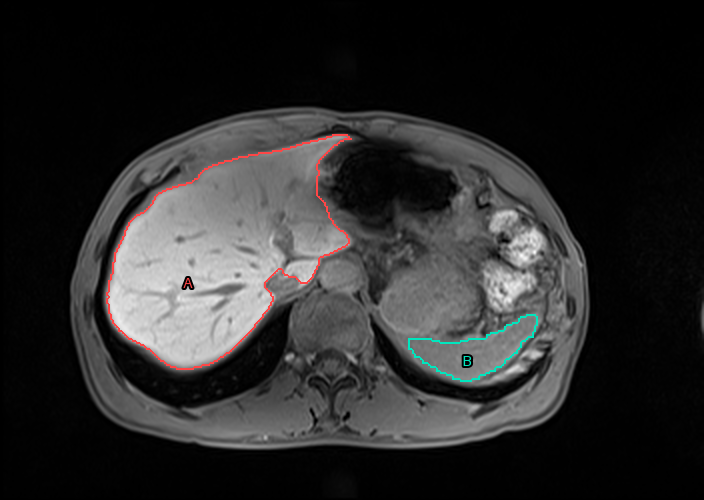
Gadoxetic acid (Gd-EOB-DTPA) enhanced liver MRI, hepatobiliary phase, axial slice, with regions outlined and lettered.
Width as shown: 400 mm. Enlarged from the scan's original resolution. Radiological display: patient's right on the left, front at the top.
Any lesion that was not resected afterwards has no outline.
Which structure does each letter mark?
A: liver
B: spleen